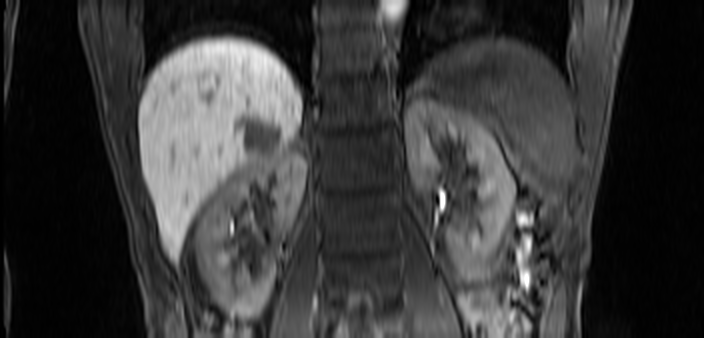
Preoperative liver MRI, hepatobiliary phase (gadoxetate), coronal reformatted image.
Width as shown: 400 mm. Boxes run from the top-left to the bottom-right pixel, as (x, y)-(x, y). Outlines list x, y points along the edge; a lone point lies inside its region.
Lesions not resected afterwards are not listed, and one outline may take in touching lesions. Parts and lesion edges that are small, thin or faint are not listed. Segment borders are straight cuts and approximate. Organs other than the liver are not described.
Segment VI (right posterior section, inferior): outline (140, 148) (283, 148) (283, 151) (271, 152) (269, 157) (249, 157) (242, 168) (235, 168) (228, 179) (221, 180) (213, 194) (209, 194) (193, 212) (179, 254) (179, 267) (175, 268) (158, 241) (158, 217) (146, 180) (142, 178). Segment VII (right posterior section, superior) lies at outline (205, 37) (238, 37) (241, 42) (256, 42) (259, 48) (267, 48) (291, 75) (301, 91) (301, 120) (295, 135) (287, 138) (284, 147) (138, 146) (138, 112) (146, 80) (169, 53) (186, 48) (189, 42) (202, 42). The lesion lies at outline (245, 121) (276, 121) (283, 133) (279, 151) (271, 152) (269, 157) (248, 157) (242, 146), in segment VII with extension into segment VI, 26 mm across on this slice, darker than the surrounding parenchyma.